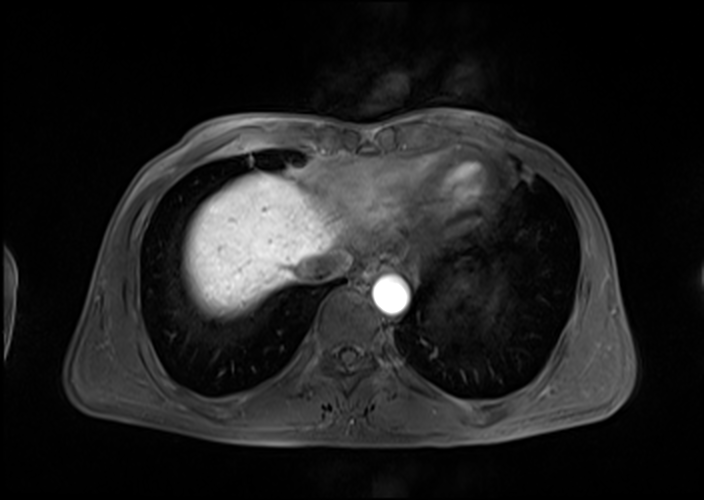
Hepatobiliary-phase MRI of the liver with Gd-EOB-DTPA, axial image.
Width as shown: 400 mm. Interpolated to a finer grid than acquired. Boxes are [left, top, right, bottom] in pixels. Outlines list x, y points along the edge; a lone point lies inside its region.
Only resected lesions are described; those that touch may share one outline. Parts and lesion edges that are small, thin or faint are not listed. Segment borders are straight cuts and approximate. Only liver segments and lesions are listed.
S7 is seen at (225, 287). S8 is seen at (262, 221).
No resected lesion lies on this slice.